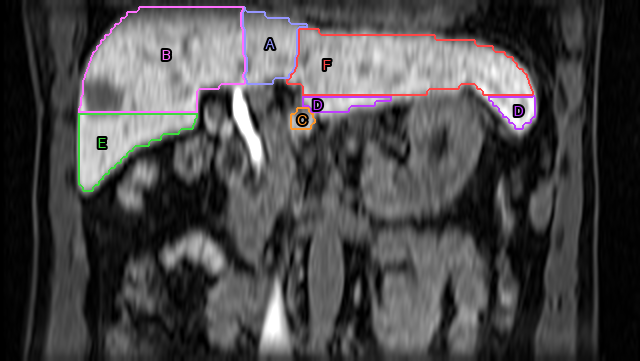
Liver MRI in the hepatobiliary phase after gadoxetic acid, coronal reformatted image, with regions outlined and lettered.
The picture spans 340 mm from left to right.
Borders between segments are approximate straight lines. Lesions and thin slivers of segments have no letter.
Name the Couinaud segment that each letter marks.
A: segment IV
B: segment VIII
C: segment I
D: segment III
E: segment V
F: segment II